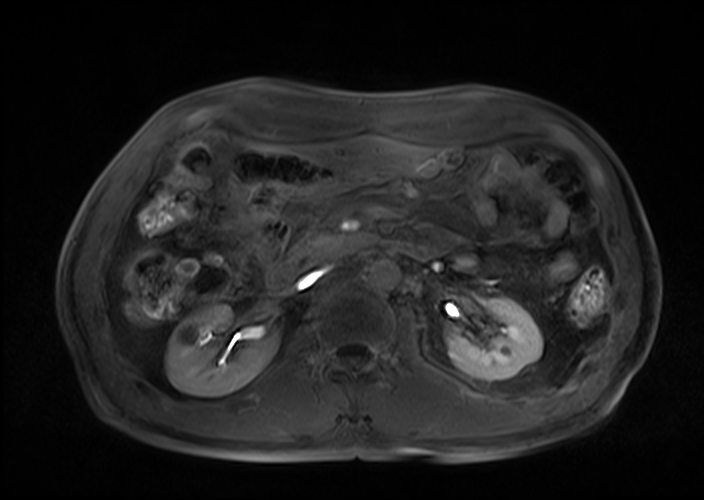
Gd-EOB-DTPA MRI, hepatobiliary phase, before liver resection, axial slice.
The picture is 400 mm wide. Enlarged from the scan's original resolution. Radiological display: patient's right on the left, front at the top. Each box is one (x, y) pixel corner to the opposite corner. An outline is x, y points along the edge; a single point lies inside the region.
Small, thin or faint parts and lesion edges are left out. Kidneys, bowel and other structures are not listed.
The right back muscle group (paraspinal) lies at outline 296,372 309,376 316,384 335,384 345,396 343,411 333,425 319,435 269,439 238,437 190,427 178,417 182,412 237,414 257,410 258,398 266,388. The left back muscle group (paraspinal) is seen at (412, 404).